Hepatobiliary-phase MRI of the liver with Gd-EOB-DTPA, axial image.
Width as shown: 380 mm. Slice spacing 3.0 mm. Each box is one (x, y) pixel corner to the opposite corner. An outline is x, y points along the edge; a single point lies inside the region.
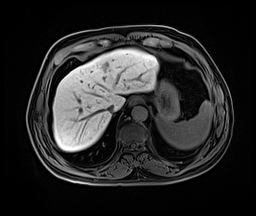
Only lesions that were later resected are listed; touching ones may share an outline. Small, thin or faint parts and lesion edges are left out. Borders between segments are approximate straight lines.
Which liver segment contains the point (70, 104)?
Segment VIII (right anterior section, superior).
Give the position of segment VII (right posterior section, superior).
Outline 102,111 108,111 111,115 111,117 108,121 107,127 103,130 101,135 92,144 79,150 69,151 62,148 57,143 53,132 53,127.
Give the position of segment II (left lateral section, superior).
Outline 123,48 139,48 155,56 158,63 158,69 156,73 157,81 155,86 151,90 146,92 118,92 115,94 113,93 114,91 107,79 97,59 97,57 108,52.
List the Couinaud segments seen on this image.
Segments I, II, IV, VII and VIII.
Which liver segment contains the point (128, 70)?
Segment II (left lateral section, superior).
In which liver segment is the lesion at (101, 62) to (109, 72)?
Segment II.
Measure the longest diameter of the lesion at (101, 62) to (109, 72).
About 17 mm.